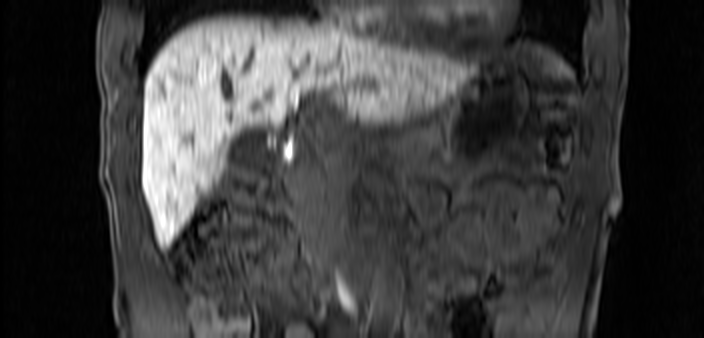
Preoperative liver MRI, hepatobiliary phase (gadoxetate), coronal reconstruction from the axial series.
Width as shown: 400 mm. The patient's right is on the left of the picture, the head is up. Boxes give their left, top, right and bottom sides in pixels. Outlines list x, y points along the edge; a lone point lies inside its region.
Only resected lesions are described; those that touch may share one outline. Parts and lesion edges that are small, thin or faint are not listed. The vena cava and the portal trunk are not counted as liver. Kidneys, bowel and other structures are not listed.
The liver lies at outline (207, 16) (334, 26) (378, 37) (385, 48) (419, 48) (479, 67) (466, 89) (423, 120) (398, 126) (347, 120) (335, 141) (318, 135) (312, 115) (285, 115) (276, 136) (237, 131) (223, 178) (181, 236) (159, 247) (140, 172) (144, 75) (163, 42). The hepatic lesion occupies left=312, top=95, right=347, bottom=141, measuring 26 mm on this slice, hypointense to the surrounding liver.